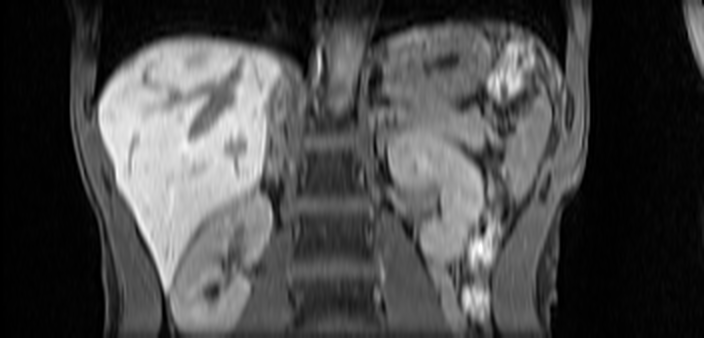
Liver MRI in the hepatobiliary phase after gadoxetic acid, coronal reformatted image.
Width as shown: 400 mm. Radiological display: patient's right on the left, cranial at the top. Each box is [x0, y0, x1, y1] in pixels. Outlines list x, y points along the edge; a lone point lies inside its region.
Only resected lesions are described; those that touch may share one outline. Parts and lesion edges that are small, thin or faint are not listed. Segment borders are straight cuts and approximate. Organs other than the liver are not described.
{"segment V": "(146, 153)", "segment VI": "(218, 159)", "segment VII": "(242, 77)", "segment VIII": "(158, 85)"}
This slice passes through no resected lesion.